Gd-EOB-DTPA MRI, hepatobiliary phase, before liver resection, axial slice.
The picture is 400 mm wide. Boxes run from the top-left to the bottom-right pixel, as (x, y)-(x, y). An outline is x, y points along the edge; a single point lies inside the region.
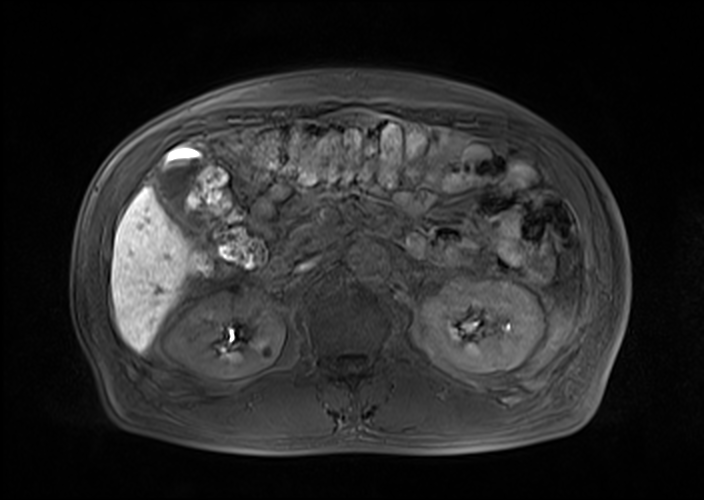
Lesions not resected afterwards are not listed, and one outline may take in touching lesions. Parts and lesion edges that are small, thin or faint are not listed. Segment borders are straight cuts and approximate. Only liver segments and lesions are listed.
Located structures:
- Segment V: (150, 261)
- Segment VI: (138, 327)
No lesion that was later resected is cut by this slice.